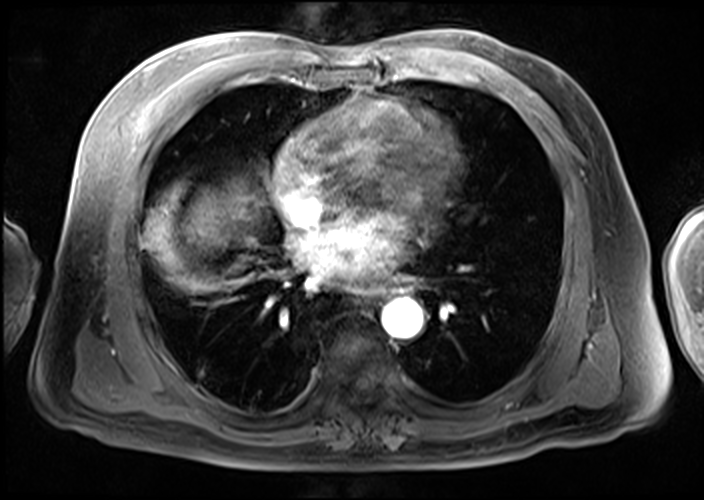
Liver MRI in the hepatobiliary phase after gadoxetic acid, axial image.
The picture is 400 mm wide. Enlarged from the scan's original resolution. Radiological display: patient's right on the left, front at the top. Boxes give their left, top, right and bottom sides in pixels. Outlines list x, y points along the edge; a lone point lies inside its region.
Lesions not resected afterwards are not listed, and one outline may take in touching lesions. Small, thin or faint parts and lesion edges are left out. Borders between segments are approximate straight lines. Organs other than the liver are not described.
Segment VIII is seen at left=184, top=188, right=243, bottom=249.
No lesion that was later resected is cut by this slice.